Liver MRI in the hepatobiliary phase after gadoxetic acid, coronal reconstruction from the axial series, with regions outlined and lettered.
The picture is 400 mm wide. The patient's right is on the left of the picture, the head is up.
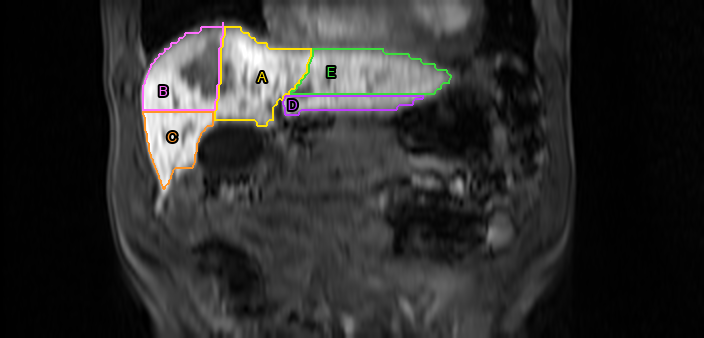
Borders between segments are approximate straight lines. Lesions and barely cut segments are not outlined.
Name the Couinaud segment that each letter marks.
A: S4
B: S8
C: S5
D: S3
E: S2